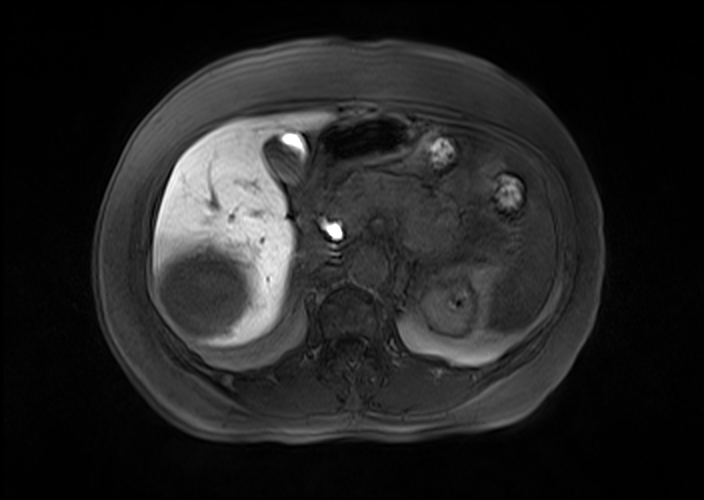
Gd-EOB-DTPA MRI, hepatobiliary phase, before liver resection, transverse slice.
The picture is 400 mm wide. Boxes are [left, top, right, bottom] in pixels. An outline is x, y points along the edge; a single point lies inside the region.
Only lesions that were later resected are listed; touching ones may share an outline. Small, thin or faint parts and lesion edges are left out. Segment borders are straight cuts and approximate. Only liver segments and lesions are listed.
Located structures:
- Segment IV: outline 310,112 312,114 331,114 333,117 323,127 311,131 305,129 280,129 269,139 266,139 258,123 260,118 271,118 280,114 309,114
- Segment V: outline 256,120 265,136 259,146 259,157 285,202 281,219 289,226 287,251 156,209 168,176 192,144 214,128 234,122 251,124
- Segment VI: outline 156,210 287,252 285,287 269,329 245,341 220,345 186,335 166,317 152,275
- Lesion: outline 206,246 237,262 245,274 247,288 247,303 239,317 225,335 217,337 184,333 164,311 158,297 158,276 166,264; located in segment VI; 53 mm across on this slice; darker than the surrounding parenchyma